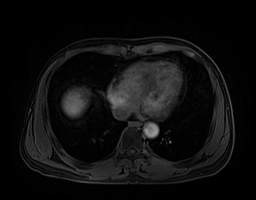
Gd-EOB-DTPA MRI, hepatobiliary phase, before liver resection, axial image.
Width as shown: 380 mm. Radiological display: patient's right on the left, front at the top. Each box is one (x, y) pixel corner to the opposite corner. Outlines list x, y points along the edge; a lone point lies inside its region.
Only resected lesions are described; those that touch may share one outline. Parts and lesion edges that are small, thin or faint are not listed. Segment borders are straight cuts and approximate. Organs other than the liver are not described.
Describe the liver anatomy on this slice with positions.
Segment 4: outline 75,88 82,88 83,89 85,89 88,92 88,96 87,95 86,95 85,94 84,94 83,93 82,93 80,91 79,91 78,90 75,89. Segment 8 occupies outline 73,89 88,97 87,99 85,100 86,103 83,110 78,115 74,116 68,114 63,107 64,97 68,92 72,91.
This slice passes through no resected lesion.